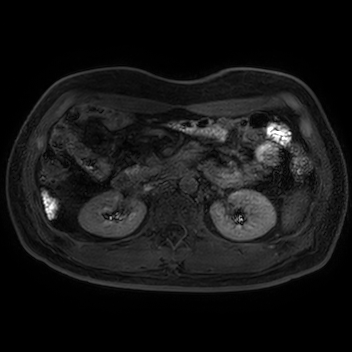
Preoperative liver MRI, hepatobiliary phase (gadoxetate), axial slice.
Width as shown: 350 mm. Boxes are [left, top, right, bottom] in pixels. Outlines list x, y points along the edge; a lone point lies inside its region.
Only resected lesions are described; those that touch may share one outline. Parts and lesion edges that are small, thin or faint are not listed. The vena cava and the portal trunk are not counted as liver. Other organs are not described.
Liver: outline 42,190 44,191 49,196 55,198 55,200 56,201 56,211 54,214 53,219 52,219 47,213 46,205 43,201 42,197 41,196 41,191. The spleen occupies outline 296,195 302,195 302,210 300,211 298,218 295,219 291,225 286,224 284,222 284,214 286,213 290,201. The right paraspinal muscle group (erector spinae) is seen at outline 143,238 146,238 158,249 169,247 172,250 171,260 166,261 160,257 163,263 158,267 116,269 91,262 80,253 84,246 100,247 107,251 120,250. The left paraspinal muscle group (erector spinae) occupies outline 208,241 221,244 240,253 243,253 246,250 263,249 274,259 274,262 270,266 254,271 207,271 188,268 183,265 182,259 177,259 176,251 179,249 186,247 194,252 198,243.